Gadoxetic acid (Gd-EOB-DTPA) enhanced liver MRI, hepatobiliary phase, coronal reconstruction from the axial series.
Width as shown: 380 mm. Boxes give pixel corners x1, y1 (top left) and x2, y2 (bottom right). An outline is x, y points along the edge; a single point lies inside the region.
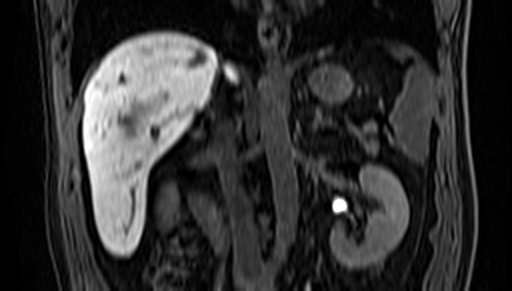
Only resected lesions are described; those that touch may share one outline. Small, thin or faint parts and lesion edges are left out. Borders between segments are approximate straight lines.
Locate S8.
Outline 143,32 154,32 160,40 176,44 185,53 189,61 189,71 185,79 167,98 165,104 86,104 86,90 104,57 125,40 141,36.
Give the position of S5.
Outline 86,105 161,105 161,107 155,116 125,116 123,120 103,120 101,124 84,124.
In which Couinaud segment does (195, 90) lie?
S7.
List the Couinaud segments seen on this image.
S1, S5, S6, S7 and S8.
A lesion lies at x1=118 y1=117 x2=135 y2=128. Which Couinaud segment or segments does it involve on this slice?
S6.
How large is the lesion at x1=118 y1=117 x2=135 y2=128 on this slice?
About 15 mm.